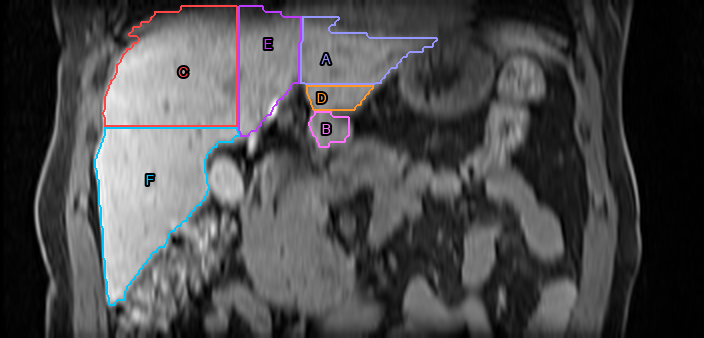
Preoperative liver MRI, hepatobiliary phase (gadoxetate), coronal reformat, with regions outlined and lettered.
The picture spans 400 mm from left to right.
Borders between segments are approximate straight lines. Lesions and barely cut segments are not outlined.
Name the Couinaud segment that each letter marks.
A: segment II
B: segment I
C: segment VIII
D: segment III
E: segment IV
F: segment V